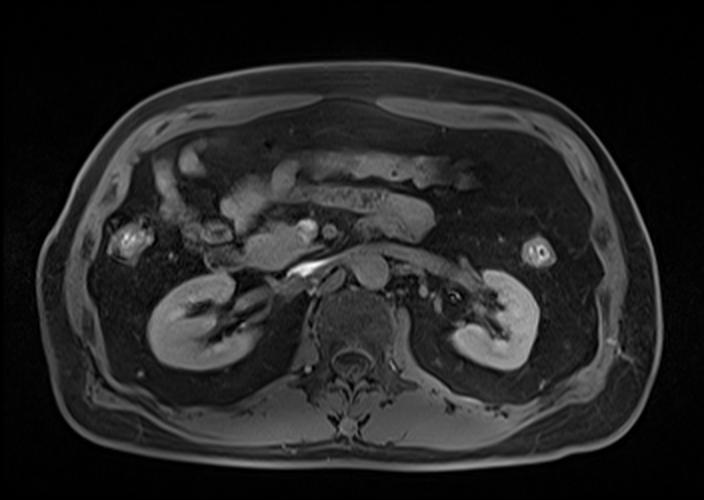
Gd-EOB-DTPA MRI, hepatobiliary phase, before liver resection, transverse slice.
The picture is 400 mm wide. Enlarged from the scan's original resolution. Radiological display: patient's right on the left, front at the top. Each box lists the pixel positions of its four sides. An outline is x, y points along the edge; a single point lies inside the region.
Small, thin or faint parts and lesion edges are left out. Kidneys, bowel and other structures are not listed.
The right back muscle group (paraspinal) is seen at outline (288, 390) (301, 390) (312, 406) (326, 394) (337, 394) (341, 398) (341, 409) (329, 418) (333, 426) (331, 435) (291, 443) (240, 443) (202, 435) (188, 425) (192, 418) (204, 414) (251, 414) (264, 402). The left back muscle group (paraspinal) occupies outline (406, 390) (421, 390) (439, 396) (445, 402) (446, 412) (481, 408) (501, 414) (505, 425) (491, 435) (459, 445) (366, 439) (362, 435) (364, 420) (354, 411) (356, 400) (362, 394) (377, 392) (386, 402) (391, 402).